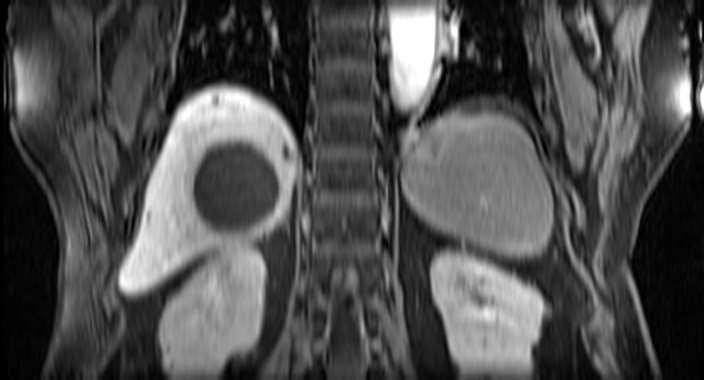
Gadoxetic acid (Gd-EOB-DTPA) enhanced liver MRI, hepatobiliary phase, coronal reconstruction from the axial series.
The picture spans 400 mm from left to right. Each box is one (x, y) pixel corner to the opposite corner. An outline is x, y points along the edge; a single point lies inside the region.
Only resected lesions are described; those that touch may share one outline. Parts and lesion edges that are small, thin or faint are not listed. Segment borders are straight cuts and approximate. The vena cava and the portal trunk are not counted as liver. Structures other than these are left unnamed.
The liver occupies outline 199,90 250,90 283,117 291,128 289,135 295,138 297,154 289,209 264,242 215,242 212,247 203,247 192,263 164,284 127,300 118,275 136,241 134,233 142,220 148,180 180,106 194,100. The spleen lies at outline 449,116 504,116 529,143 533,167 545,180 547,230 539,246 522,258 493,252 490,247 469,242 466,236 437,231 418,215 406,193 404,175 410,159 432,141.
This slice passes through no resected lesion.